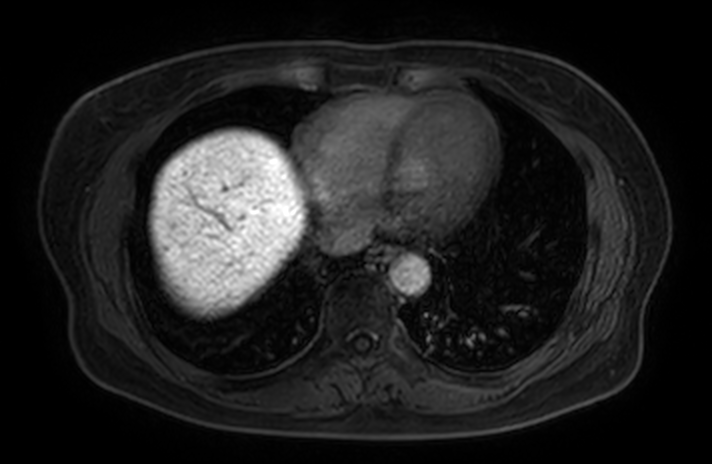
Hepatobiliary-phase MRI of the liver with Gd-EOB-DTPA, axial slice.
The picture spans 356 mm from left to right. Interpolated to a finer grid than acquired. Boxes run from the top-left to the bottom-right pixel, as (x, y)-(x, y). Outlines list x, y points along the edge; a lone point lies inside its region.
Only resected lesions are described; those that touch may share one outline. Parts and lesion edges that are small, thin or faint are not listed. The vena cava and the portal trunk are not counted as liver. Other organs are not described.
{"liver": "outline (226, 132) (257, 134) (279, 150) (299, 194) (301, 229) (279, 265) (251, 295) (237, 305) (213, 313) (196, 313) (176, 299) (164, 275) (152, 229) (156, 184) (164, 168) (182, 150)"}
This slice passes through no resected lesion.